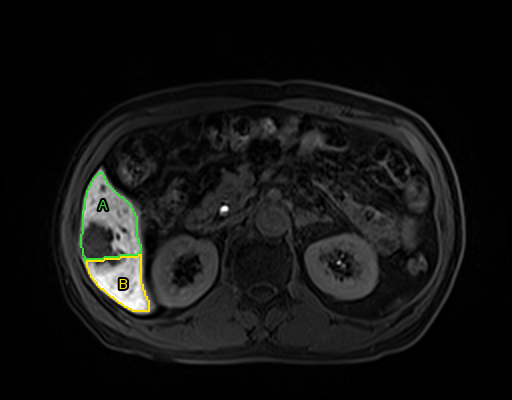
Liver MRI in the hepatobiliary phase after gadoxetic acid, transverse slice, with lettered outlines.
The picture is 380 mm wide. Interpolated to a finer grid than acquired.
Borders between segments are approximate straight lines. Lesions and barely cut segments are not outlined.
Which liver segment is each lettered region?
A: segment V
B: segment VI